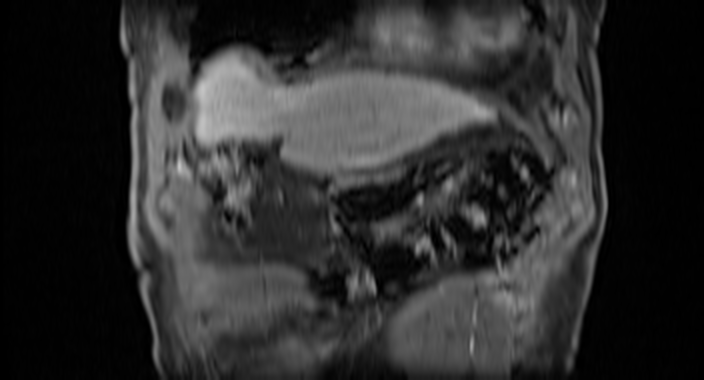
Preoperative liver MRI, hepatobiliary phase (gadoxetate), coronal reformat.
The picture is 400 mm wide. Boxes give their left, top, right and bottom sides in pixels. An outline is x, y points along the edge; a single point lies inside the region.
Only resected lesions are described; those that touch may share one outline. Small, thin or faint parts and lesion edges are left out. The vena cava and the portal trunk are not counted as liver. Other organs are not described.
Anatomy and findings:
- Liver: left=194, top=48, right=497, bottom=173
No resected lesion lies on this slice.